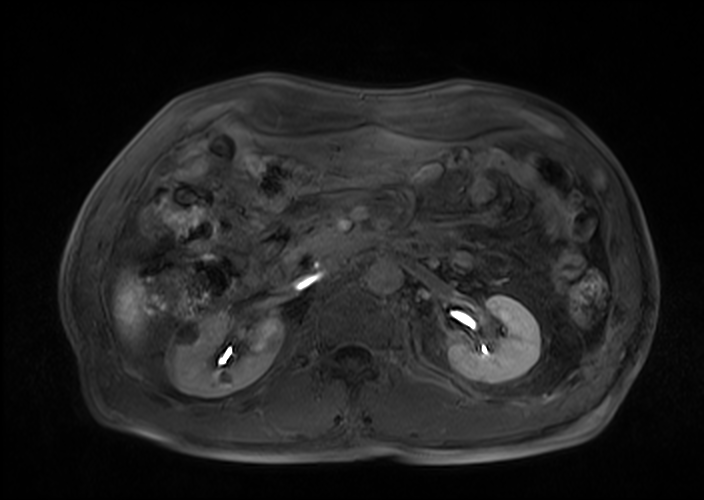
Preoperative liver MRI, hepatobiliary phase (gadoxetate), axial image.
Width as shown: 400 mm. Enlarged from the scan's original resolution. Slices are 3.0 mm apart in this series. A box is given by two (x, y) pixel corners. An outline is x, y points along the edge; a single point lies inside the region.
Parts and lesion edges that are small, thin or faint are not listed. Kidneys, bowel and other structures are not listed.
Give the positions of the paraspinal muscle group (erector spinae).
The right paraspinal muscle group (erector spinae) lies at (194, 378)-(343, 439). The left paraspinal muscle group (erector spinae) lies at (404, 408).